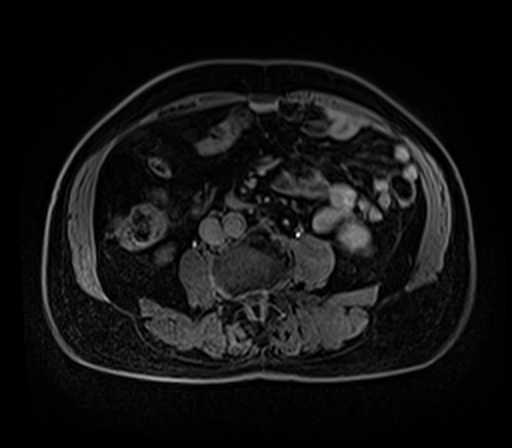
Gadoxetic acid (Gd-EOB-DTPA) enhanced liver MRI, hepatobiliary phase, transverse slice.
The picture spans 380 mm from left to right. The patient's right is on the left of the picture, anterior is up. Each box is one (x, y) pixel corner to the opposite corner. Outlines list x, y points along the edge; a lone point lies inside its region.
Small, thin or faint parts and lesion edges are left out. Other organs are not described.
The right back muscle group (paraspinal) occupies (144, 310) to (249, 357). Left back muscle group (paraspinal): (272, 306) to (367, 353).